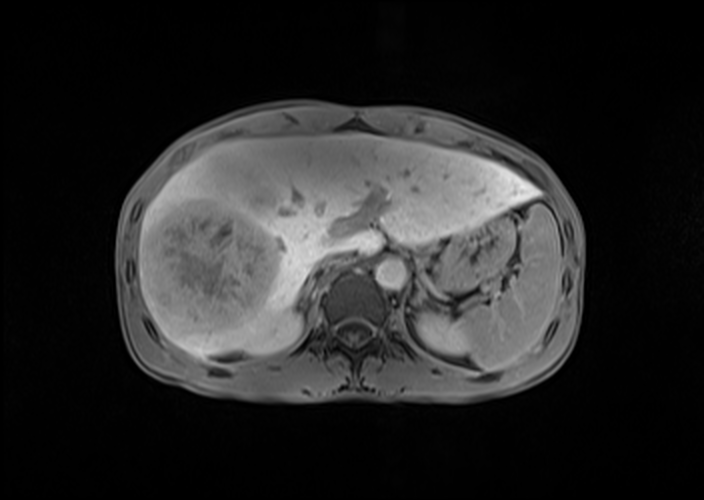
Preoperative liver MRI, hepatobiliary phase (gadoxetate), axial image.
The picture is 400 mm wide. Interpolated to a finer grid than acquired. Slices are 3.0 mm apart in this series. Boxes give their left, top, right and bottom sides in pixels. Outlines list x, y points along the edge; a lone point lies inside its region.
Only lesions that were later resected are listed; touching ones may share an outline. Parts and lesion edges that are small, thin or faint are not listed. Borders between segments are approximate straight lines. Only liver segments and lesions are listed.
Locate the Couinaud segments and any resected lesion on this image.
S1: outline (360, 228) (375, 228) (383, 234) (385, 241) (381, 246) (381, 251) (373, 255) (360, 255) (355, 251) (336, 251) (334, 249) (336, 240) (345, 236) (348, 232). S2 is seen at outline (402, 136) (442, 148) (469, 150) (517, 172) (539, 186) (541, 193) (503, 215) (457, 233) (409, 243) (390, 239) (380, 231) (380, 214) (390, 200) (385, 193) (381, 197) (372, 196). S4: outline (354, 130) (401, 139) (377, 182) (375, 193) (366, 197) (351, 215) (340, 219) (333, 229) (252, 139). S7 occupies outline (170, 180) (187, 186) (317, 258) (299, 288) (295, 303) (285, 310) (281, 321) (247, 345) (217, 353) (194, 353) (166, 335) (142, 293) (138, 279) (142, 222) (152, 198). S8 lies at outline (240, 138) (251, 138) (333, 230) (333, 253) (318, 259) (172, 179) (182, 166) (212, 146). The focal liver lesion lies at outline (204, 196) (219, 198) (263, 224) (283, 248) (283, 265) (263, 305) (245, 319) (227, 327) (178, 331) (156, 307) (144, 285) (146, 234) (152, 222) (168, 208) and outline (226, 156) (251, 168) (256, 174) (265, 174) (279, 196) (277, 207) (258, 209) (255, 205) (248, 205) (224, 185) (216, 175) (216, 160), located in S7, longest diameter 82 mm here (largest piece), hypointense relative to the liver.